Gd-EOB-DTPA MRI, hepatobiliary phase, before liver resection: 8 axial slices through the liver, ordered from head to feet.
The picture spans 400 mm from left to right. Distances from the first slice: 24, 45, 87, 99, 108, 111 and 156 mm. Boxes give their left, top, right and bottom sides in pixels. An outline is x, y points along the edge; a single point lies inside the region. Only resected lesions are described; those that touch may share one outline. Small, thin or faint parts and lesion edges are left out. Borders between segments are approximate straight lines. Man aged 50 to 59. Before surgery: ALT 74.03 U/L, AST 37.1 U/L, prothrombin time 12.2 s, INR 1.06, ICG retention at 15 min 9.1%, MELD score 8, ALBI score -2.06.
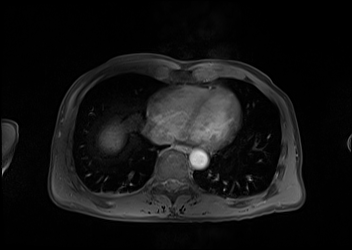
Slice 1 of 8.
Seen here: segment VIII.
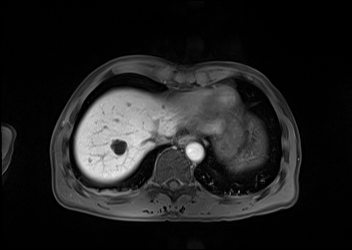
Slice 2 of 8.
Seen here: segments II, IV, VII and VIII.
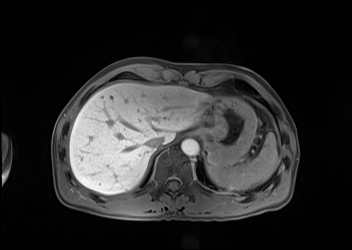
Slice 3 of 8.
Seen here: segments I, II, IV, VII and VIII.
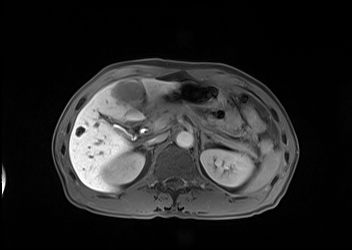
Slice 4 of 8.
Seen here: segments III, IV, V and VI. Lesion at left=112, top=80, right=144, bottom=105, lying in segment IV, measuring 38 mm on this slice, hypointense relative to the liver.
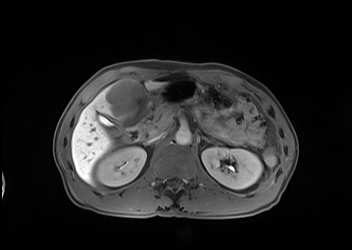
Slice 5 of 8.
Seen here: segments III, IV, V and VI. Lesion at left=105, top=78, right=145, bottom=118, lying in segment IV, 49 mm across on this slice, hypointense to the surrounding liver.
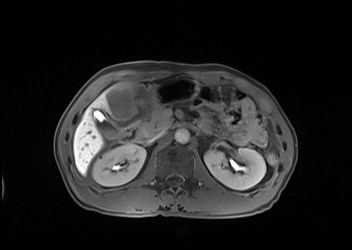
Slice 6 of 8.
Seen here: segments IV, V and VI. Lesion at left=105, top=88, right=137, bottom=119, located in segment IV, measuring 42 mm on this slice, darker than the surrounding parenchyma.
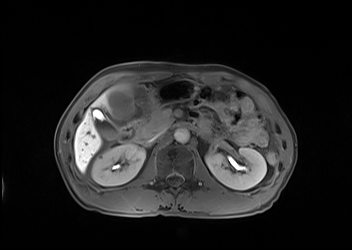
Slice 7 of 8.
Seen here: segments IV, V and VI. Lesion at left=107, top=90, right=133, bottom=117, located in segment IV, measuring 36 mm on this slice, hypointense to the surrounding liver.
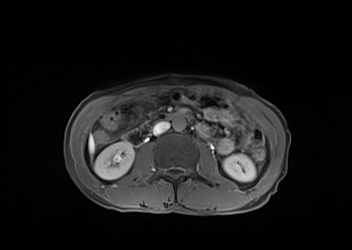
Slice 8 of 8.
Seen here: segment VI.
Overall: lesion in segment IV, up to 49 mm across; later resected. Histology of the resected specimen: hepatocellular carcinoma.
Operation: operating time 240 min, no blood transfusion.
No post-hepatectomy liver failure of grade B or C was recorded.